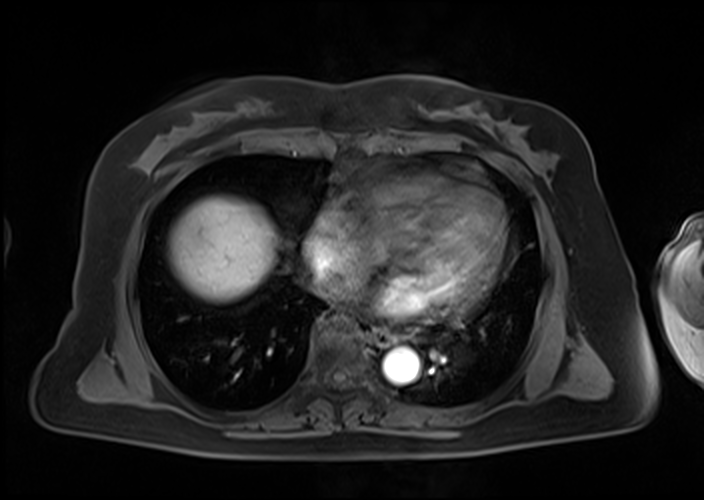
Liver MRI in the hepatobiliary phase after gadoxetic acid, axial image.
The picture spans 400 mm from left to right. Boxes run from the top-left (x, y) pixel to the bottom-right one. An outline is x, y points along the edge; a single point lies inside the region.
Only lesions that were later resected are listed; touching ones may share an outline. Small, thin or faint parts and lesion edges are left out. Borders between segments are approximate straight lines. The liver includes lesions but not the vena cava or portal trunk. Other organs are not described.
Located structures:
- Liver: (172, 200) to (271, 297)
This slice passes through no resected lesion.